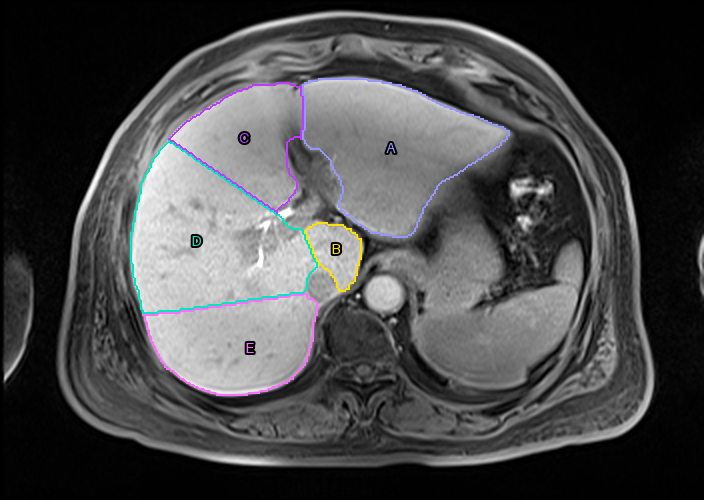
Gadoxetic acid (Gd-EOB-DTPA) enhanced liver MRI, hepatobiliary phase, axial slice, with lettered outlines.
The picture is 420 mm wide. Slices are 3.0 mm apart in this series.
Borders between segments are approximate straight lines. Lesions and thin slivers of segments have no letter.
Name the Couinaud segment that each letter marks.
A: segment 2
B: segment 1
C: segment 4
D: segment 5
E: segment 6